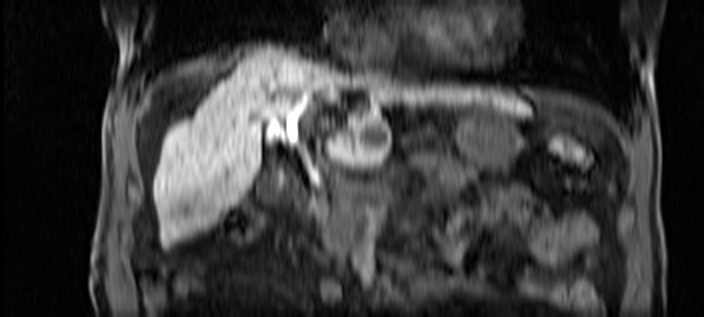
Gd-EOB-DTPA MRI, hepatobiliary phase, before liver resection, coronal reformatted image.
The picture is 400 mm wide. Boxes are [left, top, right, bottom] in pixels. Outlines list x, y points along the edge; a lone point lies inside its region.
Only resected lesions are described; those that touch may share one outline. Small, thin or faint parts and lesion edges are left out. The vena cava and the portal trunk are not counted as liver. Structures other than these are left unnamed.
{"liver": "outline 252,48 281,48 345,79 386,74 421,85 505,85 531,114 389,99 377,107 391,133 389,157 330,157 328,138 348,130 364,96 343,89 335,99 293,99 284,115 261,122 259,167 241,199 210,226 163,247 154,181 168,133 192,120", "lesion": "[358, 127, 389, 152]; longest diameter 19 mm here; darker than the surrounding parenchyma"}